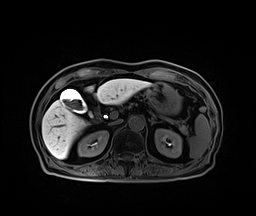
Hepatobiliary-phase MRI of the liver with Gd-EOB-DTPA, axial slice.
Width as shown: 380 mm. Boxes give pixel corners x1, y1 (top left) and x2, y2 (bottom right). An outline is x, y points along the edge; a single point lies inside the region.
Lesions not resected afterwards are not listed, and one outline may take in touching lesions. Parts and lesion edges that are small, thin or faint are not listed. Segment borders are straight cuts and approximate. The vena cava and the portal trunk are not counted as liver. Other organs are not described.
The liver is seen at x1=42 y1=101 x2=84 y2=158 and x1=97 y1=78 x2=149 y2=103. Spleen: x1=189 y1=114 x2=209 y2=156. The right paraspinal musculature lies at x1=78 y1=159 x2=123 y2=175. Left paraspinal musculature: x1=130 y1=159 x2=179 y2=175.
No lesion that was later resected is cut by this slice.